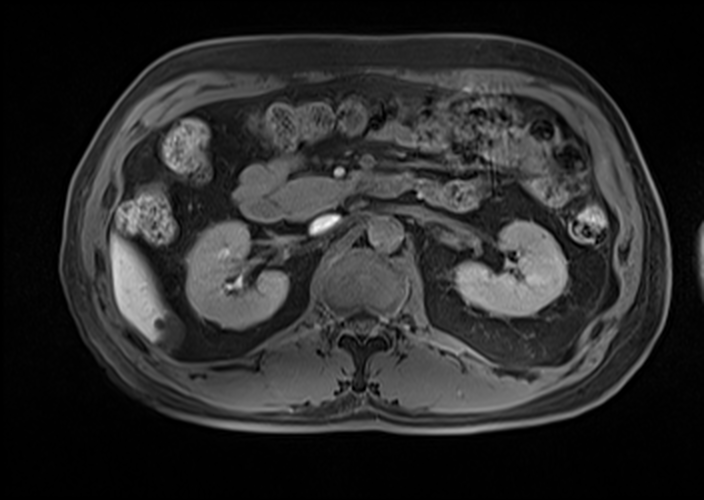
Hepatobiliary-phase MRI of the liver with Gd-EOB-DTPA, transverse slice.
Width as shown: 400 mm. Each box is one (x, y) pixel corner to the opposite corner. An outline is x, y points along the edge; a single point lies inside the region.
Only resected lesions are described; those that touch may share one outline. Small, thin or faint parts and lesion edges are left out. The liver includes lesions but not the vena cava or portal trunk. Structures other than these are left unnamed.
The liver is seen at outline 110,232 117,232 145,264 145,271 163,307 181,326 183,335 177,345 150,341 122,315 112,285. The right paraspinal muscle group (erector spinae) is seen at (200, 344) to (353, 405). Left paraspinal muscle group (erector spinae): (370, 346) to (525, 411).
No lesion that was later resected is cut by this slice.